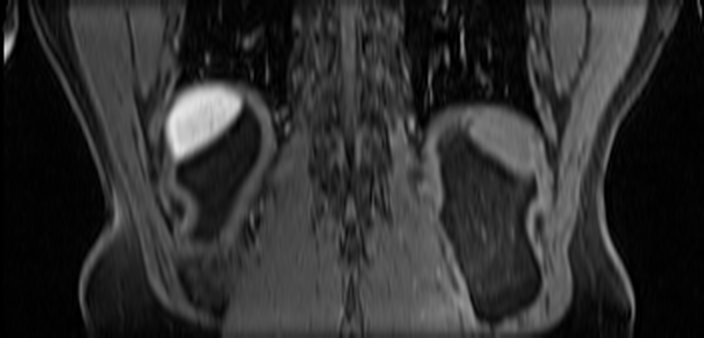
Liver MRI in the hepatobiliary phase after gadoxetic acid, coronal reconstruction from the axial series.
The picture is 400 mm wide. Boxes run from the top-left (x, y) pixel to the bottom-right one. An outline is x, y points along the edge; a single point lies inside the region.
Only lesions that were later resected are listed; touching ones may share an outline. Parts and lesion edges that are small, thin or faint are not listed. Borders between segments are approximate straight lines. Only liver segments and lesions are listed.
Segment VI lies at outline 168,143 207,143 207,146 199,147 196,152 191,152 189,157 170,157. Segment VII: outline 198,85 227,85 229,90 240,90 237,114 210,142 168,142 166,128 172,107 181,95 196,90.
This slice passes through no resected lesion.